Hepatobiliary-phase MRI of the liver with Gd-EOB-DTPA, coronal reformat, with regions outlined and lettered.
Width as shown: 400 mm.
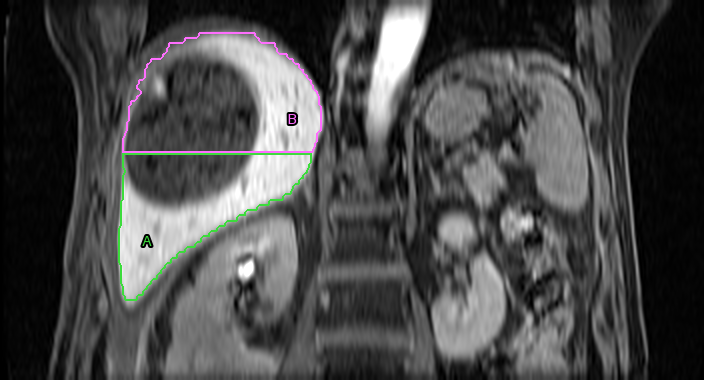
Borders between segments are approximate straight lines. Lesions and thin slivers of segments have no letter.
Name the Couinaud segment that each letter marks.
A: S6
B: S7